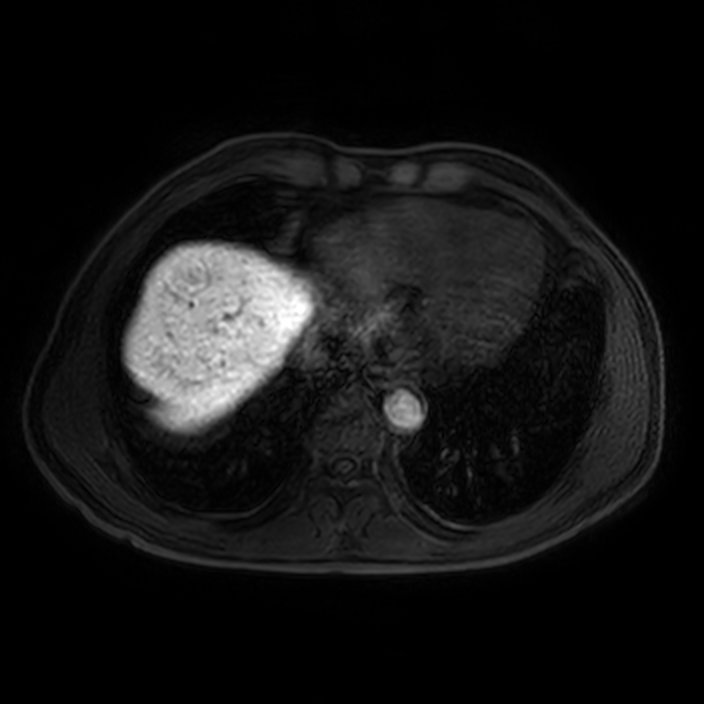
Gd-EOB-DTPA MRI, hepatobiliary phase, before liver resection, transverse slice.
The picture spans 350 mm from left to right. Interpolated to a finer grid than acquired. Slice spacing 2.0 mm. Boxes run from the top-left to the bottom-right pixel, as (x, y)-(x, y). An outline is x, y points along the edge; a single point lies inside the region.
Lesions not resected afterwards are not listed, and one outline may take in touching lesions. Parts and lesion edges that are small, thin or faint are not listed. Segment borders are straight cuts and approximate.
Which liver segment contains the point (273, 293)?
S4.
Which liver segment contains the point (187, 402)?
S7.
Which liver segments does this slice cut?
S4, S7 and S8.
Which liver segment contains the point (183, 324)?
S8.